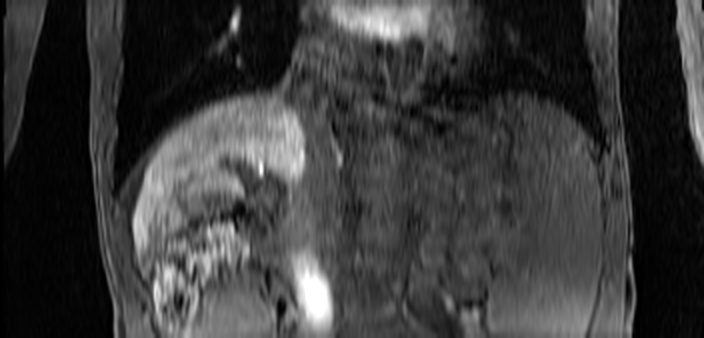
Gadoxetic acid (Gd-EOB-DTPA) enhanced liver MRI, hepatobiliary phase, coronal reformat.
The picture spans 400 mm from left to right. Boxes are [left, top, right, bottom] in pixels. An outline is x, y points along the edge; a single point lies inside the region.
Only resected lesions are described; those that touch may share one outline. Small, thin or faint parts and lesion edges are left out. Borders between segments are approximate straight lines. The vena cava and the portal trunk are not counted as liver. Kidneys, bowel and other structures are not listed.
On this slice:
- Liver: outline 227,100 286,100 294,106 307,138 305,178 294,179 292,184 283,179 245,184 245,194 224,194 222,189 191,194 179,202 180,210 169,212 168,221 159,223 164,231 149,233 147,252 136,252 134,212 140,180 158,133 166,132 171,121 196,116 209,106 224,106
- Spleen: [486, 111, 605, 337]
This slice passes through no resected lesion.